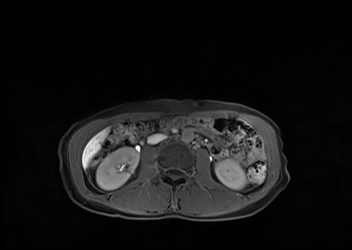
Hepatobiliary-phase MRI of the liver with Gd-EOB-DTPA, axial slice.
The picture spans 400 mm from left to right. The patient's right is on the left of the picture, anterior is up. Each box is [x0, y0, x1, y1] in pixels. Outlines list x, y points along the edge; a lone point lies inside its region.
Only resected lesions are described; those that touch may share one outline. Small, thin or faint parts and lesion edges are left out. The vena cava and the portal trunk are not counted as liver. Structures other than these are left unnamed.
{"liver": "outline 106,127 109,127 109,131 107,133 107,135 106,135 105,137 100,142 100,148 98,150 98,151 97,151 90,158 86,166 86,168 83,168 82,155 83,154 84,148 87,145 87,143 98,132 104,129", "right back muscle group (paraspinal)": "outline 150,185 155,188 161,187 167,193 167,206 164,209 130,211 113,205 110,201 112,196 119,192", "left back muscle group (paraspinal)": "outline 193,187 207,191 223,190 224,192 233,193 240,198 240,203 233,208 213,213 183,212 179,206 180,199 177,195 182,188 190,189"}
No resected lesion lies on this slice.